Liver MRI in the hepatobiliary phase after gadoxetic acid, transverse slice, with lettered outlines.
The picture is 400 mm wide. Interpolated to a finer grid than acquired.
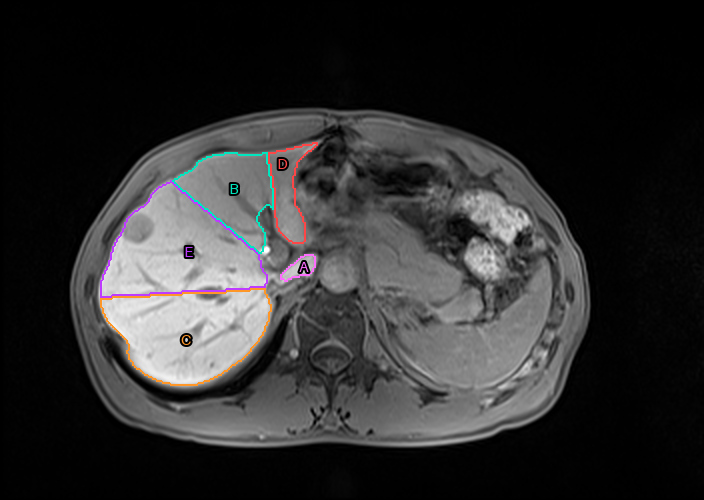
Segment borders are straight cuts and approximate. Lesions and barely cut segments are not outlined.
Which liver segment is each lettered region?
A: segment I
B: segment IV
C: segment VII
D: segment III
E: segment VIII